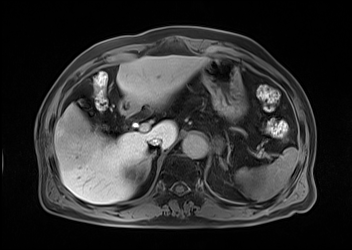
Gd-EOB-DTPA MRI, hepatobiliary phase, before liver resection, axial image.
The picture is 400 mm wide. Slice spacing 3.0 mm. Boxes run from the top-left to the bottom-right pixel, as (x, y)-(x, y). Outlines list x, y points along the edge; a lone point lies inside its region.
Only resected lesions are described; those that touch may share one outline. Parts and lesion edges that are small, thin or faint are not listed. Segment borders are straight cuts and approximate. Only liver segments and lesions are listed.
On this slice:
- Couinaud segment I: (146, 120)-(176, 149)
- Couinaud segment III: (117, 55)-(209, 107)
- Couinaud segment V: outline (72, 103) (83, 114) (86, 126) (92, 132) (105, 137) (112, 142) (116, 142) (118, 138) (126, 132) (145, 134) (147, 148) (145, 151) (60, 174) (55, 152) (54, 134) (57, 122) (66, 108)
- Couinaud segment VI: outline (142, 152) (149, 154) (150, 168) (143, 182) (135, 190) (134, 193) (124, 201) (112, 204) (92, 204) (75, 196) (61, 181) (60, 175) (62, 174)
No lesion that was later resected is cut by this slice.